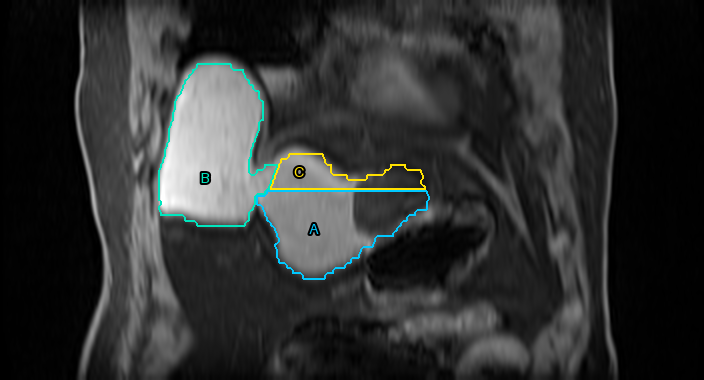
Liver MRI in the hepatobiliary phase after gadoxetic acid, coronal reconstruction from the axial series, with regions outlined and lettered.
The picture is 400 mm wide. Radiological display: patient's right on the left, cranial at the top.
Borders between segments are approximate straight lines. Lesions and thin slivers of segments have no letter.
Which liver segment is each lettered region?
A: segment III
B: segment IV
C: segment II